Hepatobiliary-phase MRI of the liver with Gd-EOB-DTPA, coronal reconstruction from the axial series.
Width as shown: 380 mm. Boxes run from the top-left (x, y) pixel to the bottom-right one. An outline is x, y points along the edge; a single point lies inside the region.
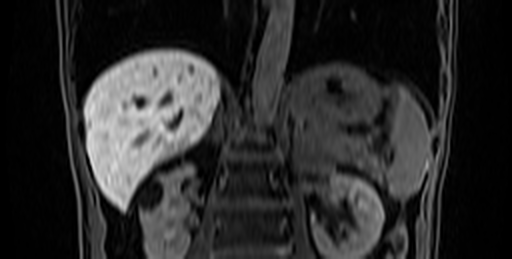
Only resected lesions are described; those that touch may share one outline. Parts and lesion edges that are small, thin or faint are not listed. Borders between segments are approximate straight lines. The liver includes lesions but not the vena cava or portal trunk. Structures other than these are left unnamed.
{"liver": "(84, 49) to (219, 209)", "spleen": "(388, 85) to (429, 197)"}